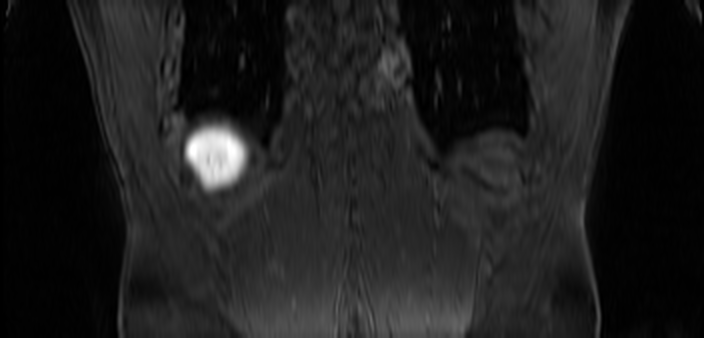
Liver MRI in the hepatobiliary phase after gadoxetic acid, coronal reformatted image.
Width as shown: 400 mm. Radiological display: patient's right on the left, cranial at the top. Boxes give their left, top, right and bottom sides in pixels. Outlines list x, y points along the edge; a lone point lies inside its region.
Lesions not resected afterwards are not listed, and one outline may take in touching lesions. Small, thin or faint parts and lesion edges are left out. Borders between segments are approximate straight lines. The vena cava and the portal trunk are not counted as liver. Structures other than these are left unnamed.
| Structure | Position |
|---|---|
| liver | outline (199, 132) (228, 132) (239, 143) (243, 149) (243, 162) (234, 179) (226, 179) (224, 184) (203, 184) (198, 178) (198, 170) (188, 157) (188, 143) |
This slice passes through no resected lesion.